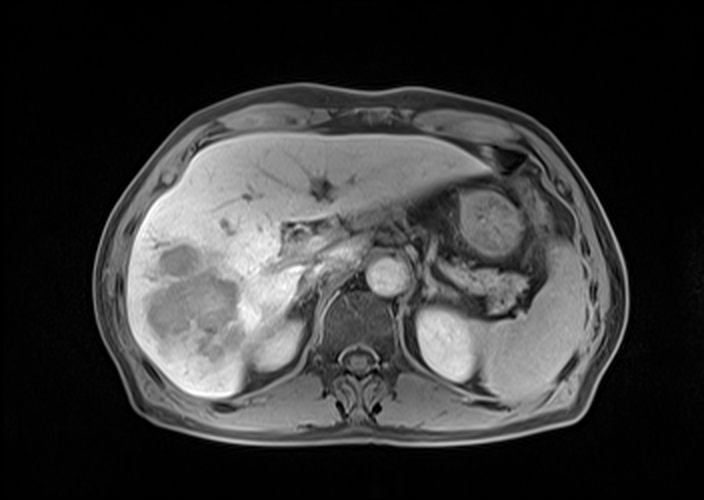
Hepatobiliary-phase MRI of the liver with Gd-EOB-DTPA, transverse slice.
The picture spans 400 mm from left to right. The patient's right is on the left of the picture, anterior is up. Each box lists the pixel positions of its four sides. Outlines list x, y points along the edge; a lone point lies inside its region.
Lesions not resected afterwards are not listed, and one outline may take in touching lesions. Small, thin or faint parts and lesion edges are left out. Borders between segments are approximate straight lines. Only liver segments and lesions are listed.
{"segment 1": "(351, 251)", "segment 3": "outline (352, 134) (435, 138) (457, 146) (489, 166) (491, 171) (452, 177) (419, 193) (371, 207) (330, 213) (334, 186) (328, 179) (328, 138)", "segment 4": "outline (272, 132) (317, 134) (327, 138) (327, 177) (314, 179) (309, 193) (314, 200) (329, 204) (329, 213) (313, 219) (284, 219) (278, 227) (192, 163) (212, 144) (248, 134)", "segment 5": "outline (190, 164) (273, 222) (279, 228) (277, 257) (288, 266) (301, 266) (303, 271) (291, 287) (132, 327) (128, 315) (128, 274) (136, 236) (154, 202) (182, 179)", "segment 6": "outline (292, 286) (295, 291) (283, 313) (266, 325) (247, 346) (239, 385) (225, 397) (208, 399) (182, 391) (148, 357) (132, 331) (132, 328) (152, 322)", "hepatic lesion": "outline (180, 246) (195, 250) (208, 268) (239, 288) (237, 311) (239, 323) (245, 330) (245, 341) (241, 349) (228, 355) (219, 367) (205, 355) (181, 351) (164, 353) (160, 340) (148, 325) (148, 306) (158, 291) (148, 274) (164, 250); located in segments 5 and 6; 74 mm across on this slice"}